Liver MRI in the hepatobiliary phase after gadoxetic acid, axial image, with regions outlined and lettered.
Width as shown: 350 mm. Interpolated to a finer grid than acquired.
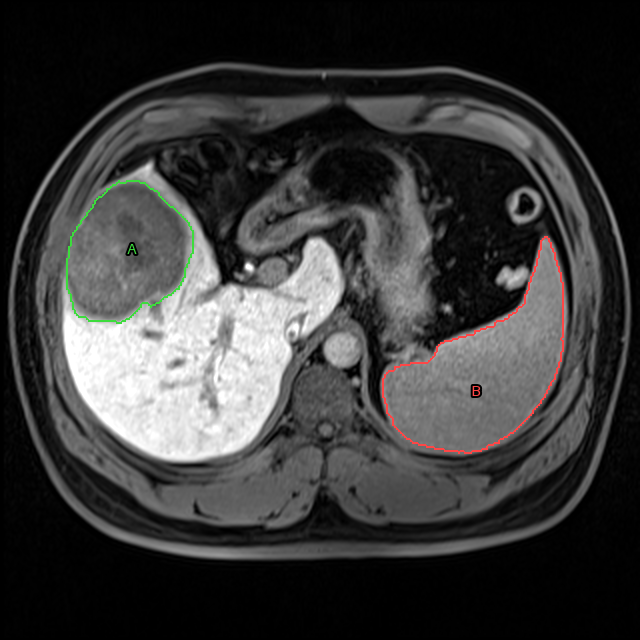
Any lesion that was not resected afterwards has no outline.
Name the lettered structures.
A: focal liver lesion (later resected)
B: spleen